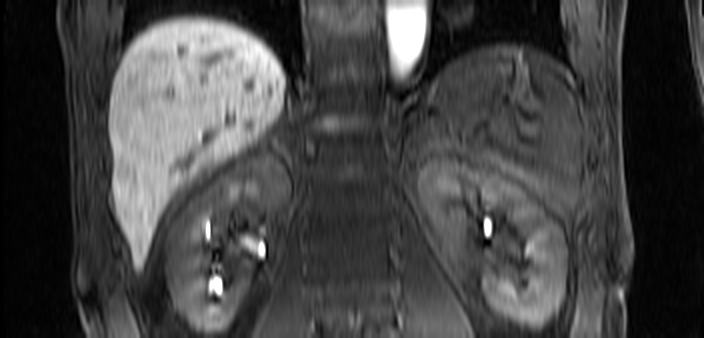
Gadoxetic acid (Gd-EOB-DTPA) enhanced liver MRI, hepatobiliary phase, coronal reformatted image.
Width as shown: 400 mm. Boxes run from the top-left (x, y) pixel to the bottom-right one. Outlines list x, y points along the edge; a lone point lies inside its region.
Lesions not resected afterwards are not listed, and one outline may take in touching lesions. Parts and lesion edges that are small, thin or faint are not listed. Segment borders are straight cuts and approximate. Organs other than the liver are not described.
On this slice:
- Segment 5: outline 110,121 171,121 167,141 163,143 155,162 147,163 135,173 129,183 123,186 121,194 115,196 115,200 112,188 114,154 110,141
- Segment 6: outline 172,121 270,121 271,125 246,147 231,152 212,168 201,168 173,191 159,212 138,267 116,209 116,196 135,174 156,162 168,141
- Segment 7: outline 173,16 210,16 213,21 230,21 232,26 238,26 241,32 248,32 269,48 285,80 281,109 275,120 172,120 172,112 180,104 178,54 168,30 168,22
- Segment 8: outline 157,21 167,22 167,30 175,43 179,70 177,109 171,112 171,120 110,120 112,85 122,59 140,33 155,26
No lesion that was later resected is cut by this slice.